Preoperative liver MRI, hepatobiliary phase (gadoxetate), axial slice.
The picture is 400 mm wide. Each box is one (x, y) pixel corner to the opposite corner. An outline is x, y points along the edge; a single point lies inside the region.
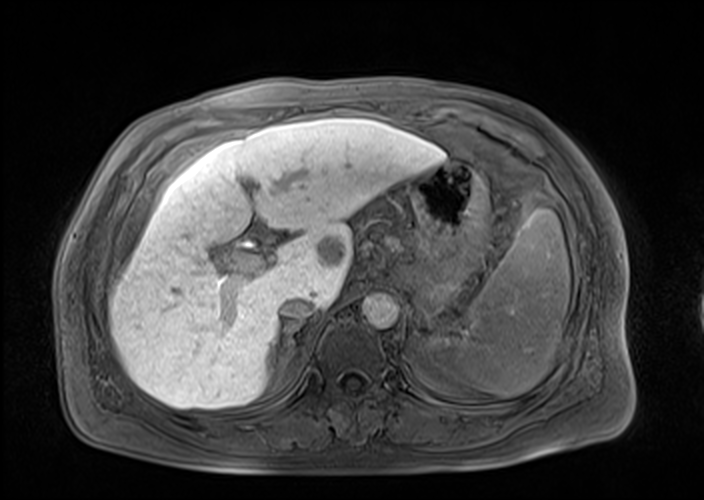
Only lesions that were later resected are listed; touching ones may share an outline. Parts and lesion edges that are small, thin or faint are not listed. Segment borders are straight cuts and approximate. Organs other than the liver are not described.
Segment I (caudate lobe) lies at (313, 267). Segment III (left lateral section, inferior) is seen at (317, 173). Segment IV (left medial section): (209, 196). Segment V (right anterior section, inferior) is seen at (172, 257). Segment VI (right posterior section, inferior) lies at (189, 352). The focal liver lesion occupies (314, 232) to (347, 269), in segment I, longest diameter 22 mm here, hypointense to the surrounding liver.